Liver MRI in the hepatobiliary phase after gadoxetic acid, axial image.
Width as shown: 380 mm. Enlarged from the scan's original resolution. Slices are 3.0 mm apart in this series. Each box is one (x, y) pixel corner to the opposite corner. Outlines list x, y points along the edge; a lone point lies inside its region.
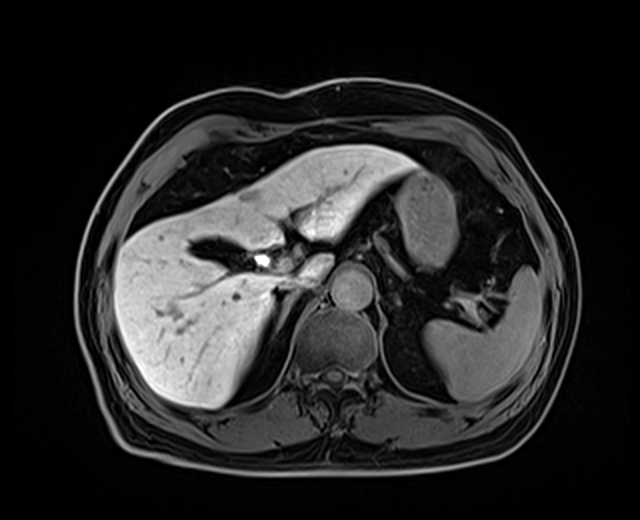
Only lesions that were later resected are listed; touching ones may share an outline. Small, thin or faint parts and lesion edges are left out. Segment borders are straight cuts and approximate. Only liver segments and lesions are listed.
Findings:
- Segment I: (318, 266)
- Segment III: outline 350,144 369,144 399,152 407,156 415,167 380,181 363,198 339,233 327,239 312,239 298,227 298,212 292,207 290,192 278,170 306,152
- Segment IV: outline 274,172 279,172 283,178 291,198 291,209 277,222 281,239 267,247 246,247 227,235 214,233 200,210 253,186
- Segment V: outline 194,210 201,212 213,230 213,233 189,242 187,251 194,258 221,266 228,276 259,274 271,276 275,283 157,307 116,311 114,274 122,246 142,228
- Segment VI: outline 266,286 273,286 269,290 271,307 261,322 253,351 237,376 231,395 221,405 184,405 150,387 126,347 116,312 157,308